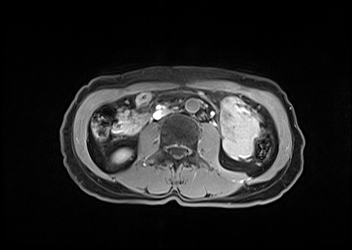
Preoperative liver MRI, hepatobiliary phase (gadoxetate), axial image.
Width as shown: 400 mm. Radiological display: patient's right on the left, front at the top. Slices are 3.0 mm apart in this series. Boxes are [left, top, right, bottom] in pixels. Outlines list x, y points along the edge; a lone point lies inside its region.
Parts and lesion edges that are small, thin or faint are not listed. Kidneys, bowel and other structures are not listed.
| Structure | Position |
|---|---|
| right paraspinal musculature | outline 157,167 166,168 171,172 171,189 168,193 150,192 145,187 143,189 132,188 124,184 121,180 126,174 134,173 147,168 155,170 |
| left paraspinal musculature | outline 185,169 202,170 215,174 221,179 237,180 239,185 233,191 226,193 209,192 203,196 187,196 182,194 179,190 181,187 179,184 179,177 181,172 |